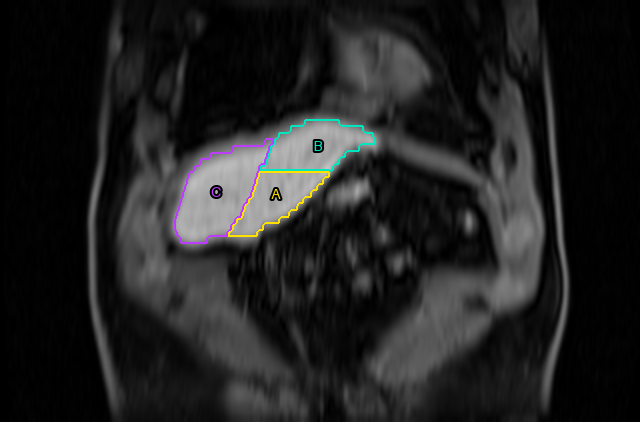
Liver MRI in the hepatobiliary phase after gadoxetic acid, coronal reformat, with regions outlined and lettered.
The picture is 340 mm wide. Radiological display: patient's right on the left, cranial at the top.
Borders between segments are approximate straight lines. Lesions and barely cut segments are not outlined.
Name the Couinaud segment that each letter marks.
A: segment III
B: segment II
C: segment IV